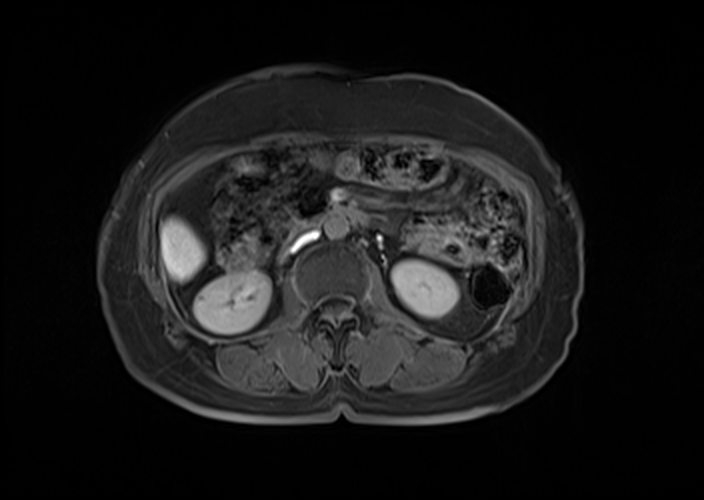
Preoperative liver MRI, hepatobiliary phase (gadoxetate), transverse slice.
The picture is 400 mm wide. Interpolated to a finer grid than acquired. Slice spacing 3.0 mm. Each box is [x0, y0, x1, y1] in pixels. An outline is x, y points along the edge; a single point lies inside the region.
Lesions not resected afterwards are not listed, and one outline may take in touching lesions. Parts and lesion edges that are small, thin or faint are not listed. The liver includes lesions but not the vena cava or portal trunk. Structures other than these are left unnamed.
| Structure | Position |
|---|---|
| liver | outline 172,212 185,218 197,232 205,250 203,267 185,281 178,281 168,273 160,255 160,234 164,220 |
| right back muscle group (paraspinal) | outline 282,332 307,334 310,338 323,334 327,338 331,353 319,372 317,385 288,383 281,389 244,389 226,379 218,363 224,348 255,348 258,342 |
| left back muscle group (paraspinal) | outline 382,326 409,334 412,354 426,342 449,340 463,352 461,371 453,379 427,387 396,387 395,373 389,383 364,383 362,370 348,357 348,344 354,330 369,336 |
This slice passes through no resected lesion.